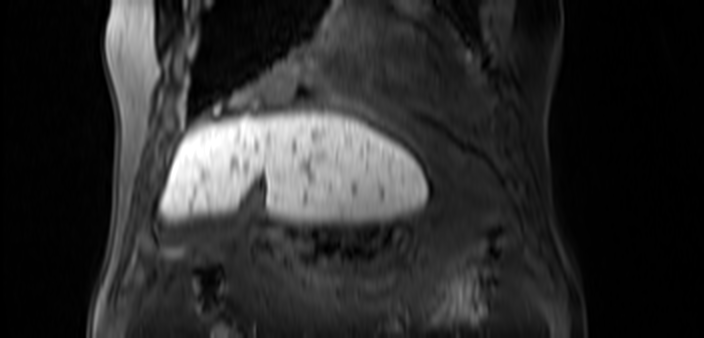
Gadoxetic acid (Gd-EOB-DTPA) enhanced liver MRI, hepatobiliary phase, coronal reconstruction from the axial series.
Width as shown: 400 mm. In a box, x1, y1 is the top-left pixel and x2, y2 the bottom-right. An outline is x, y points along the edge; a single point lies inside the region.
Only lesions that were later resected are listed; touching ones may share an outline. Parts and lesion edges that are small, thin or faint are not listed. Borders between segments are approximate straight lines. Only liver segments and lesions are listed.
{"Couinaud segment II": "(324, 140)", "Couinaud segment III": "(314, 196)", "Couinaud segment IV": "(217, 165)"}